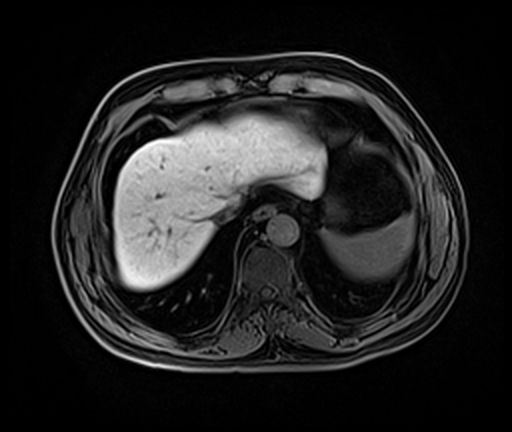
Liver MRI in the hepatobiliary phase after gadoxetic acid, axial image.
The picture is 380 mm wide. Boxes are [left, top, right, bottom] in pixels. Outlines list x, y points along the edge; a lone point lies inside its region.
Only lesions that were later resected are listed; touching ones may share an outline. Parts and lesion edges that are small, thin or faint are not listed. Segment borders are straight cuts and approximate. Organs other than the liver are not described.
Segment 2: outline 250,112 271,112 289,118 303,124 321,140 327,156 327,165 323,172 323,193 317,199 298,197 291,191 271,185 246,185 235,195 232,193 200,124 211,122 221,126 232,116. Segment 4 lies at outline 196,124 199,124 217,165 235,196 233,199 122,171 124,162 138,146 160,136 183,136. Segment 7 lies at outline 208,220 215,224 213,237 203,246 199,255 171,281 153,289 138,289 128,285 120,277 114,263 114,246. Segment 8: outline 120,172 129,172 231,201 219,213 210,215 207,221 114,245 114,198.
No resected lesion lies on this slice.